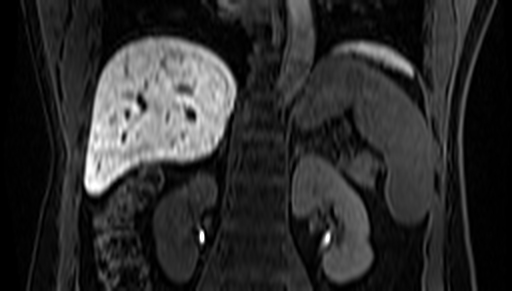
Liver MRI in the hepatobiliary phase after gadoxetic acid, coronal reconstruction from the axial series.
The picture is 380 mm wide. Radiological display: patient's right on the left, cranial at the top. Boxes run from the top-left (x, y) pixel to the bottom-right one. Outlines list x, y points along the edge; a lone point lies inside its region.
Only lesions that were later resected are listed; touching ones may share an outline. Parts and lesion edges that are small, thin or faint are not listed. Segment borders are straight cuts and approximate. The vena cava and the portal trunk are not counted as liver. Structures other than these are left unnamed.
{"liver": "outline 149,36 178,36 180,40 190,40 223,61 235,86 223,132 213,148 202,157 194,157 192,161 136,161 118,173 104,189 91,193 84,179 100,77 120,49 126,49 135,40 147,40 and outline 349,40 368,40 370,44 382,44 385,49 393,49 399,57 403,57 403,59 407,61 409,71 403,72 401,68 395,68 393,64 385,64 383,60 375,60 373,56 367,56 365,52 336,51 341,44 347,44", "spleen": "outline 336,57 349,57 385,73 409,98 429,134 427,192 431,196 425,199 427,208 417,225 400,225 392,213 386,188 390,166 384,150 362,132 356,94 342,80 320,75 322,65"}
No resected lesion lies on this slice.